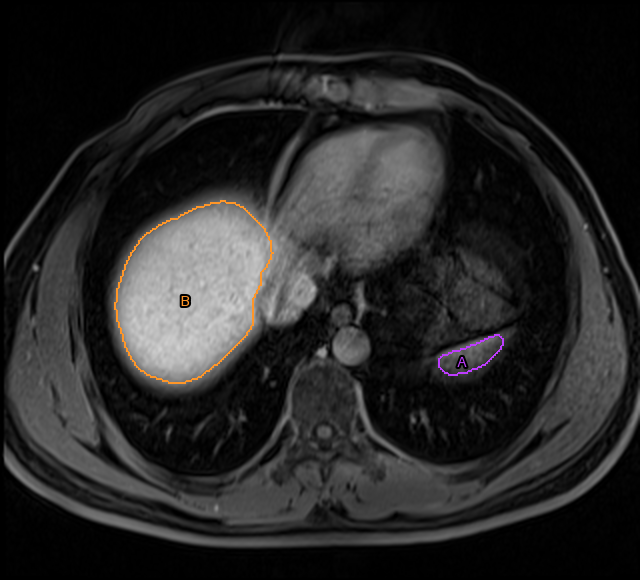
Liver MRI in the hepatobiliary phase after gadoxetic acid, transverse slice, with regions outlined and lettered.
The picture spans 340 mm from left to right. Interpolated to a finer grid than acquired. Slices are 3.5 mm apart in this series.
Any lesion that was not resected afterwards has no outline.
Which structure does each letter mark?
A: spleen
B: liver